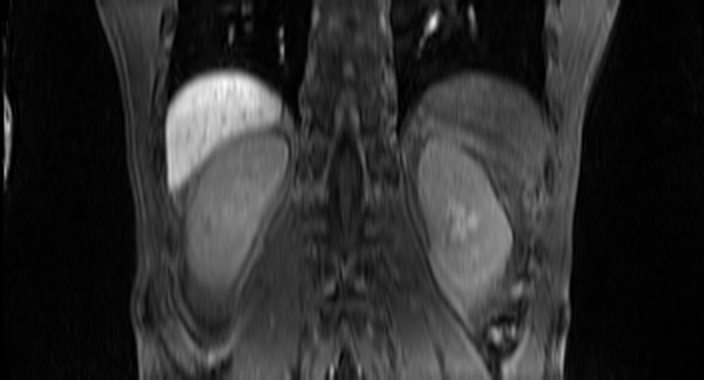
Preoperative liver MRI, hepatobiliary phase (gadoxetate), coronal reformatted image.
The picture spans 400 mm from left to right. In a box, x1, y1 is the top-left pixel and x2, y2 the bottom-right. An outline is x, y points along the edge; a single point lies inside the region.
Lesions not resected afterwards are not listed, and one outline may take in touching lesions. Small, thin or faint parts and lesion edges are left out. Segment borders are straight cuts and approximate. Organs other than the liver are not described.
On this slice:
- S6: outline 166,148 213,148 213,151 207,154 202,163 197,164 191,178 187,178 180,189 169,189 166,183
- S7: outline 218,69 239,69 241,74 248,74 258,84 264,84 277,96 277,114 254,131 231,131 218,147 166,147 164,117 170,101 191,79 198,79 201,74 216,74
This slice passes through no resected lesion.